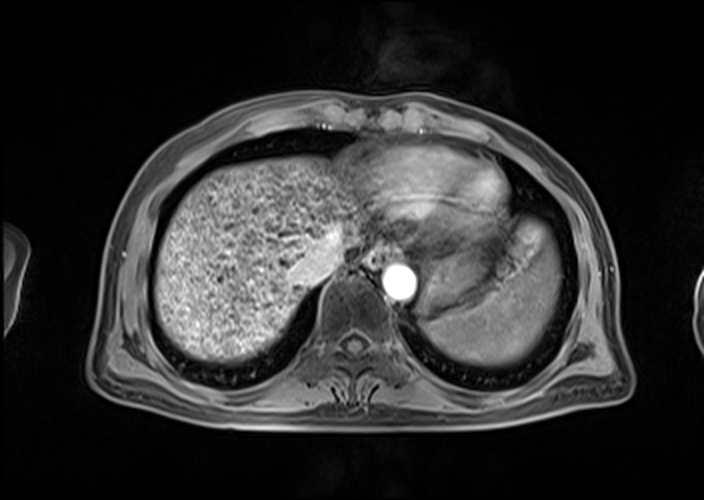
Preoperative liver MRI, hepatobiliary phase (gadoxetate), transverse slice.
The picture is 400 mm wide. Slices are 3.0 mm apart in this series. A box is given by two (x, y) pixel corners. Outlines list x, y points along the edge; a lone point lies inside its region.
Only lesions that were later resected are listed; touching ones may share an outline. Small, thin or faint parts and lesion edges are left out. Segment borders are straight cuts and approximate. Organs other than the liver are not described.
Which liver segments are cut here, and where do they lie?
Segment II (left lateral section, superior): (347, 215). Segment IV (left medial section): (289, 201). Segment VII (right posterior section, superior) lies at (235, 329). Segment VIII (right anterior section, superior): (207, 258).
No resected lesion lies on this slice.